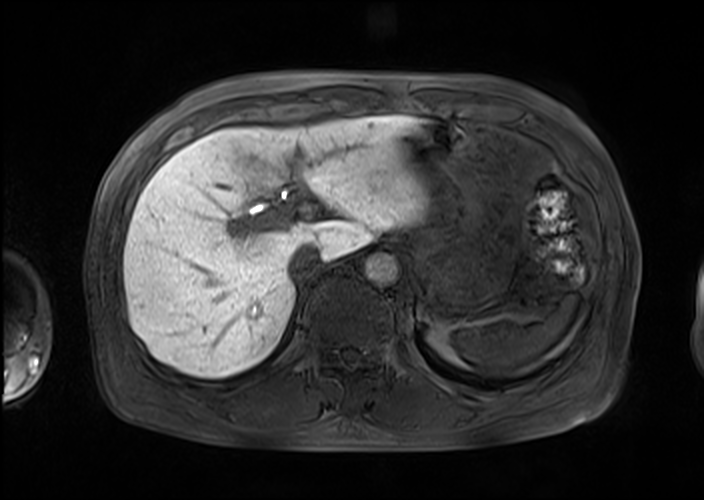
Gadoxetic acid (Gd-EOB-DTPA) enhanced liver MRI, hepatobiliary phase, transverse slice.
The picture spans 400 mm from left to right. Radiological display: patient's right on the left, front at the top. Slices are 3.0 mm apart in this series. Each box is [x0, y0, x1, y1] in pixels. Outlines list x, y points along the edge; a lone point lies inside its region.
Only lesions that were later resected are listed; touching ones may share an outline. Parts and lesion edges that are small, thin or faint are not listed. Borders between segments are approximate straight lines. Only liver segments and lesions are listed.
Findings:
- S1: outline 326,220 353,220 365,226 373,239 335,259 324,259 313,243 296,245 292,235 296,226
- S3: outline 380,116 415,120 397,138 397,145 405,167 423,192 425,203 417,219 370,231 332,207 306,183 304,170 308,158 300,147 300,128
- S4: outline 226,128 299,130 299,145 287,158 277,185 260,189 206,137
- S7: outline 244,270 285,270 293,288 293,303 277,343 253,365 217,377 194,375 158,359 134,331 126,295 126,276
- S8: outline 202,138 207,138 259,188 239,204 235,219 253,224 254,236 291,232 295,249 289,254 285,269 126,275 124,252 128,232 144,190 178,152
- Focal liver lesion: outline 232,220 239,220 240,222 253,224 255,226 255,233 251,236 251,239 248,239 243,244 241,249 236,247 232,236 228,235 228,232 226,231 228,222 231,222; in S8; longest diameter 18 mm here; hypointense relative to the liver